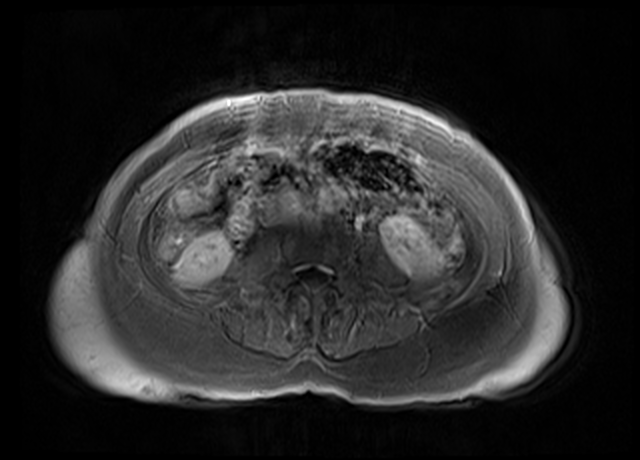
Preoperative liver MRI, hepatobiliary phase (gadoxetate), axial slice.
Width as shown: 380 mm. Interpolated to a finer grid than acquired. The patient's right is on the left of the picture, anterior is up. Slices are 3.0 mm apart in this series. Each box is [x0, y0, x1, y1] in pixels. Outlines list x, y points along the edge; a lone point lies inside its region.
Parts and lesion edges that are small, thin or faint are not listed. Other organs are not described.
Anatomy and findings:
- Right paraspinal muscle group: (278, 338)
- Left paraspinal muscle group: outline 366,306 387,306 398,316 417,312 421,316 419,329 393,345 372,345 345,357 326,357 320,334 328,320 353,308 353,330